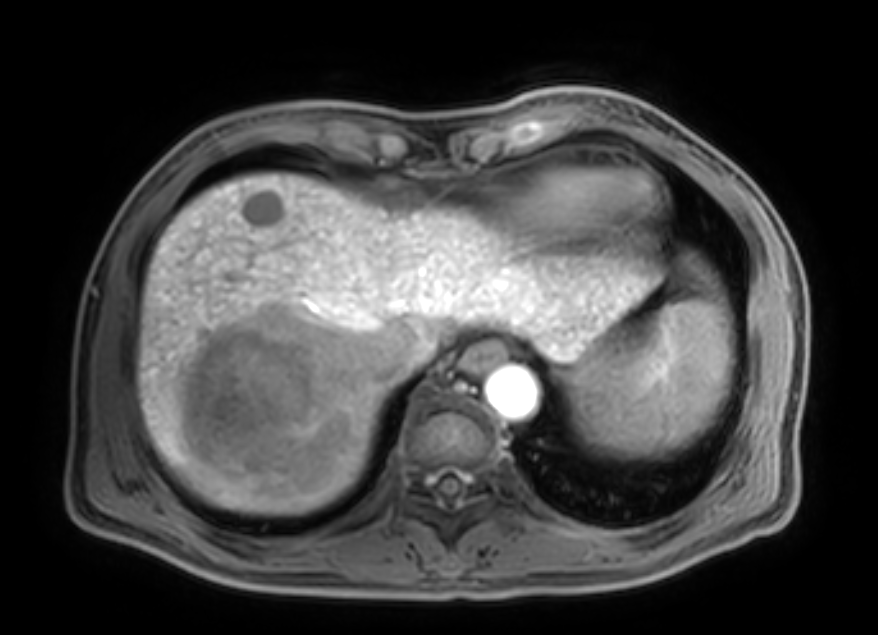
Gd-EOB-DTPA MRI, hepatobiliary phase, before liver resection, transverse slice.
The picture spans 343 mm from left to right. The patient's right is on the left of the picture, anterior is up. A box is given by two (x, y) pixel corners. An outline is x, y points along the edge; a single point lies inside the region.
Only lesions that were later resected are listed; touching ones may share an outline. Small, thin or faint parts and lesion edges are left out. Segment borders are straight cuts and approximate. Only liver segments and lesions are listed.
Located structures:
- S2: outline (416, 202) (458, 206) (531, 258) (619, 257) (651, 270) (659, 286) (638, 307) (593, 333) (570, 360) (550, 358) (526, 336) (501, 325) (443, 314) (405, 315) (387, 211) (402, 213)
- S4: outline (264, 172) (316, 178) (386, 211) (404, 315) (387, 317) (376, 310) (326, 261) (229, 183)
- S7: outline (140, 339) (342, 354) (356, 354) (365, 346) (377, 352) (389, 349) (403, 381) (381, 393) (366, 461) (354, 486) (308, 512) (234, 516) (190, 497) (160, 458) (142, 404)
- S8: outline (223, 181) (384, 315) (368, 330) (391, 333) (389, 348) (377, 351) (365, 345) (356, 353) (342, 353) (140, 338) (142, 283) (154, 245) (192, 197)
- Hepatic lesion 1: outline (278, 298) (338, 326) (387, 330) (412, 359) (407, 378) (381, 393) (371, 442) (348, 484) (300, 508) (265, 508) (237, 496) (197, 492) (184, 477) (190, 462) (176, 437) (176, 396) (203, 326) (252, 314); lying in S7 with extension into S8; 101 mm across on this slice; darker than the surrounding parenchyma
- Hepatic lesion 2: outline (263, 191) (276, 191) (284, 197) (286, 217) (283, 222) (276, 225) (254, 225) (246, 219) (244, 215) (246, 202); located in S4, partly also S8; measuring 18 mm on this slice; darker than the surrounding parenchyma